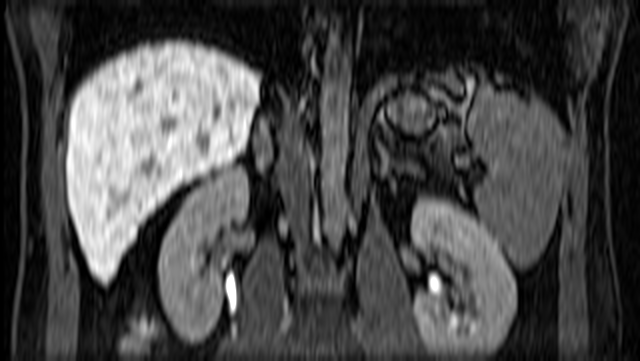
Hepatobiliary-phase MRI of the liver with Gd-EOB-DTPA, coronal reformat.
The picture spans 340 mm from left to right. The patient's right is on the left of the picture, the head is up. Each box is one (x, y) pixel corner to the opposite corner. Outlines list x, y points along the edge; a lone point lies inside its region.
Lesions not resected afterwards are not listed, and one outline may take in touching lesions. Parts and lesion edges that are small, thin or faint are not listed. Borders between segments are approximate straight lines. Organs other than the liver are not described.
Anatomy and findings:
- Segment VI (right posterior section, inferior): outline 70,130 247,130 247,139 230,163 183,179 157,202 139,221 113,274 103,281 90,269 70,207 66,179
- Segment VII (right posterior section, superior): outline 153,39 190,39 193,45 212,45 215,51 232,56 235,62 254,73 257,94 249,128 70,129 72,108 84,80 90,79 96,69 110,62 113,56 122,56 135,45 150,45